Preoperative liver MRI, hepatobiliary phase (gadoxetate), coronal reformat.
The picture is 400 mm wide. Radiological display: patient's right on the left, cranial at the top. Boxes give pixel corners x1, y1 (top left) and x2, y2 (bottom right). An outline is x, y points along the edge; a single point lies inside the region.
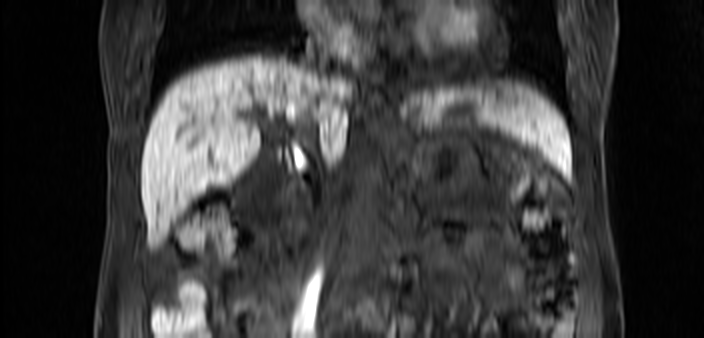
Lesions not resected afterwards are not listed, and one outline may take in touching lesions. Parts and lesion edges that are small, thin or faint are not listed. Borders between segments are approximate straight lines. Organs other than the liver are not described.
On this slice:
- Segment I: outline 329,100 338,100 341,106 344,105 347,112 347,135 343,157 338,163 331,163 328,167 320,151 320,128 316,111 321,106 326,106
- Segment II: outline 495,79 532,79 563,120 400,120 408,101 421,90 452,90 454,85 492,85
- Segment III: outline 421,121 564,121 571,149 571,183 554,163 548,162 535,142 517,142 514,136 499,136 492,126 421,126
- Segment IV: outline 316,79 326,79 329,85 333,85 333,99 329,99 327,104 321,105 318,110 316,110
- Segment V: outline 153,121 258,121 261,127 275,128 263,133 255,157 228,184 211,184 185,202 181,215 171,223 171,230 160,247 146,246 148,223 142,199 142,159
- Segment VIII: outline 239,53 266,53 269,58 292,63 303,74 314,74 315,110 281,110 271,120 260,121 154,120 166,91 183,74 192,74 203,63 236,58